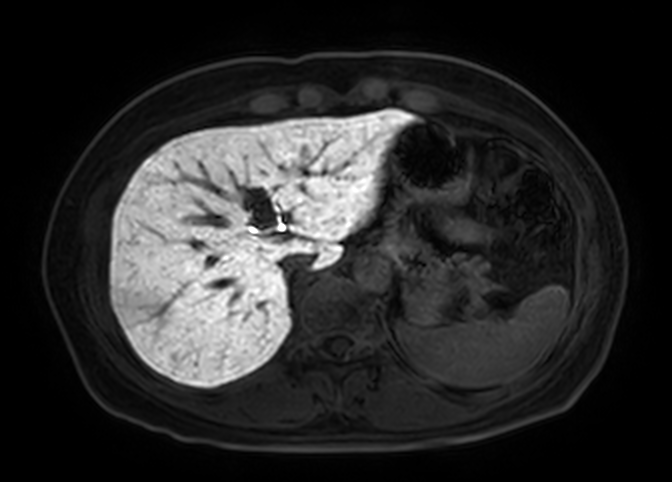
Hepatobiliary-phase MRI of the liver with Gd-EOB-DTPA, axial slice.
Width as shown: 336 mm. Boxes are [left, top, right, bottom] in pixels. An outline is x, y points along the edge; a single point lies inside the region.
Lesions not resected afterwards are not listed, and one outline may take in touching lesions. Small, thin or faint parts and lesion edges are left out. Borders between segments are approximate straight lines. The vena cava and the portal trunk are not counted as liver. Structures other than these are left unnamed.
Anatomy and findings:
- Liver: [110, 110, 419, 385]
- Spleen: outline 550,286 567,290 571,302 569,321 559,341 545,355 529,369 505,379 460,383 430,375 408,359 394,331 400,320 418,330 497,324 498,320 513,318 522,302